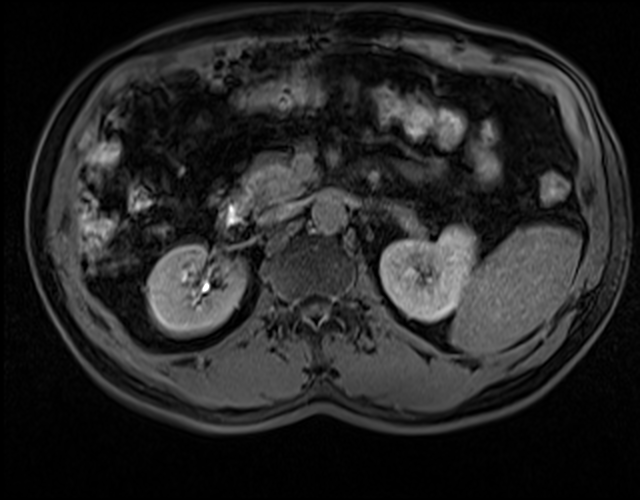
Hepatobiliary-phase MRI of the liver with Gd-EOB-DTPA, transverse slice.
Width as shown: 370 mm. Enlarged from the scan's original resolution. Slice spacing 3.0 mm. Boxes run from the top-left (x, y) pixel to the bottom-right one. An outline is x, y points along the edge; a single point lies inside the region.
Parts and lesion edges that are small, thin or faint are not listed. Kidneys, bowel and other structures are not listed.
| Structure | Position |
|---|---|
| spleen | (452, 228) to (577, 351) |
| right paraspinal muscle group | (168, 332) to (313, 405) |
| left paraspinal muscle group | (324, 334) to (485, 403) |